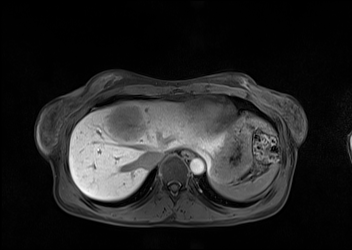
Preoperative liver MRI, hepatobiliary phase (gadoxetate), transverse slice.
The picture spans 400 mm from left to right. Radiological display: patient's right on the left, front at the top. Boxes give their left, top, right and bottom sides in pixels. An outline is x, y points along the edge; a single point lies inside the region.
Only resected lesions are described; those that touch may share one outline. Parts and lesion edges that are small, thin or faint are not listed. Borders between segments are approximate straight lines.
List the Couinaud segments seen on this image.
Segments II, IV, VII and VIII.
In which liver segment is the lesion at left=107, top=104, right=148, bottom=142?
Segment IV.
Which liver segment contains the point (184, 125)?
Segment II.